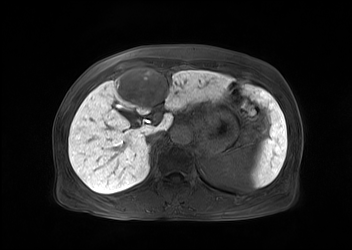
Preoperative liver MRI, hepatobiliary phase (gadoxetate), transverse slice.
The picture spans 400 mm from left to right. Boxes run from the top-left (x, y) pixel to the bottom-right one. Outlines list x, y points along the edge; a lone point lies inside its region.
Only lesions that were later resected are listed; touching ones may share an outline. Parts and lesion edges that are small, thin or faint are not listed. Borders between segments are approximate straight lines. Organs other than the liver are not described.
Segment I (caudate lobe) is seen at outline 166,113 170,113 172,115 171,124 167,129 165,130 157,130 155,132 149,135 144,135 143,133 141,133 139,131 138,129 143,125 149,125 154,127 157,126. Segment III (left lateral section, inferior): box (165, 70) to (235, 109) and outline 245,83 270,94 279,106 286,126 286,150 281,167 276,176 261,187 254,186 252,171 259,145 270,137 270,111 256,100 250,100 244,93. Segment IV (left medial section) occupies outline 140,67 156,71 166,80 168,86 166,97 158,105 152,107 144,115 139,114 134,107 126,106 118,101 103,84 105,82 113,81 120,75 127,72 129,69. Segment V (right anterior section, inferior) lies at outline 101,84 117,100 115,98 113,100 111,107 128,121 131,129 137,129 140,133 69,137 71,124 78,109 86,97. Segment VI (right posterior section, inferior) is seen at (69, 134) to (148, 193). The focal liver lesion occupies (115, 67) to (166, 107), in segment IV, measuring 60 mm on this slice, hypointense to the surrounding liver.